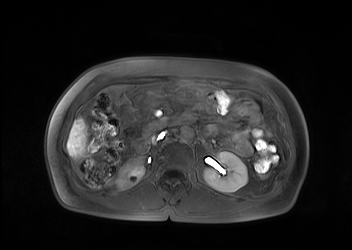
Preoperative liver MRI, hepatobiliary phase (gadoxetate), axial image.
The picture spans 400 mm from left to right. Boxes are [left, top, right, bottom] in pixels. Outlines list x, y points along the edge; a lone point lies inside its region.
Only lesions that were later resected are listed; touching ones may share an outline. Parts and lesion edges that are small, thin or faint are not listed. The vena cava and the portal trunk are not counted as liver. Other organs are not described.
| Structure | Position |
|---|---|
| liver | outline 79,118 83,118 85,121 86,139 81,152 78,155 72,155 68,148 68,141 74,123 |
| right paraspinal muscle group (erector spinae) | (148, 196) |
| left paraspinal muscle group (erector spinae) | (196, 200) |